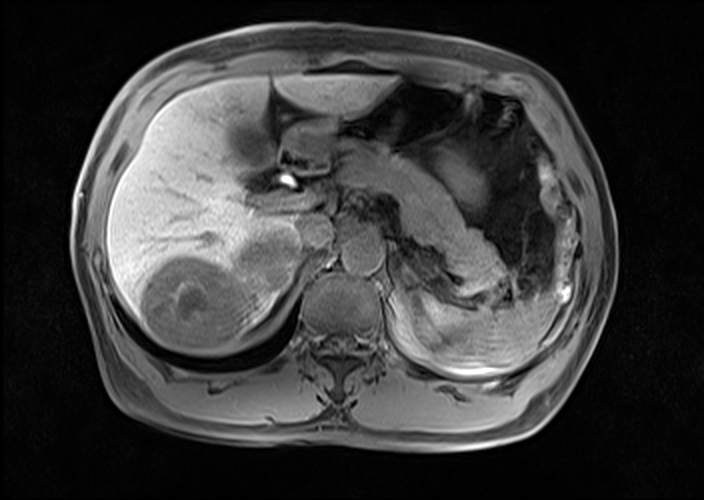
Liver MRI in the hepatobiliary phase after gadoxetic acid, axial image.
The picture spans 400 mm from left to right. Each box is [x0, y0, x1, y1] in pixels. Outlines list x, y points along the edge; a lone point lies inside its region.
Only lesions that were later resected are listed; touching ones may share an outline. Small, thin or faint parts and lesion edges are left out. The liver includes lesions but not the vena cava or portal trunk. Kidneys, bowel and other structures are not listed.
{"liver": "[108, 76, 299, 351] and [274, 74, 391, 113]", "spleen": "[450, 304, 545, 363]", "right back muscle group (paraspinal)": "[168, 362, 333, 417]", "left back muscle group (paraspinal)": "[342, 366, 505, 425]", "focal liver lesion": "[140, 224, 299, 347]; 99 mm across on this slice; hypointense relative to the liver"}